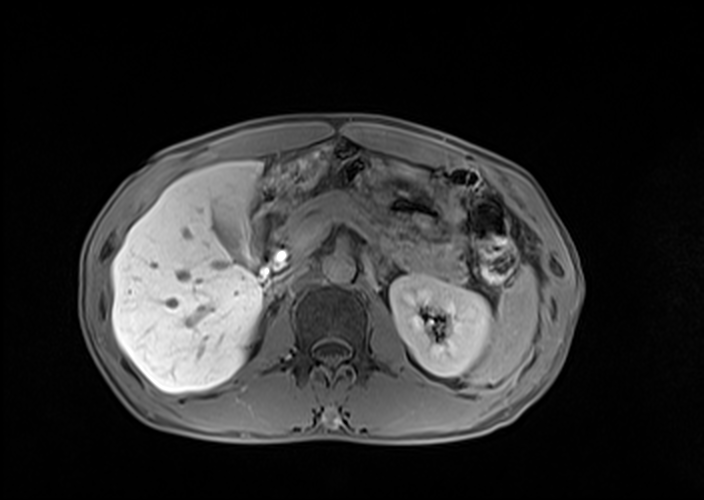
Gd-EOB-DTPA MRI, hepatobiliary phase, before liver resection, axial slice.
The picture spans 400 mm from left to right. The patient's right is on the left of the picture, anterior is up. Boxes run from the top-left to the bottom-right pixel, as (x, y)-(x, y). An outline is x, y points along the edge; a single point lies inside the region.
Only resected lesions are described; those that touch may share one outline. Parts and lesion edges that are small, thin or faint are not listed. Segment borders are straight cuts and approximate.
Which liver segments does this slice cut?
S4, S5 and S6.
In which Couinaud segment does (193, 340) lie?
S6.
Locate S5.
Outline (182, 178) (213, 214) (213, 231) (231, 261) (245, 268) (259, 287) (114, 297) (114, 260) (128, 232) (164, 190).
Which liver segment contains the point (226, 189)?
S4.
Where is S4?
Outline (226, 162) (259, 164) (259, 173) (253, 182) (245, 215) (237, 223) (218, 219) (184, 181) (188, 174).